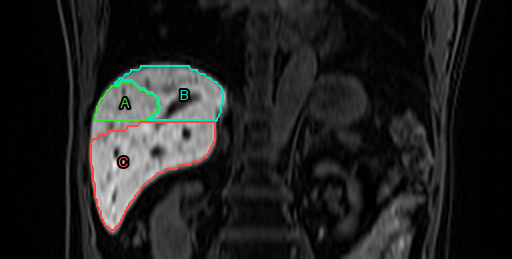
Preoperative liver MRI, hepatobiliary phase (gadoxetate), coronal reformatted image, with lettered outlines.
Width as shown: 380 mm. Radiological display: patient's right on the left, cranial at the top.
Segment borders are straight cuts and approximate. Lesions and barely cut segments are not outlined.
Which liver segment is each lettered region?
A: S8
B: S7
C: S6